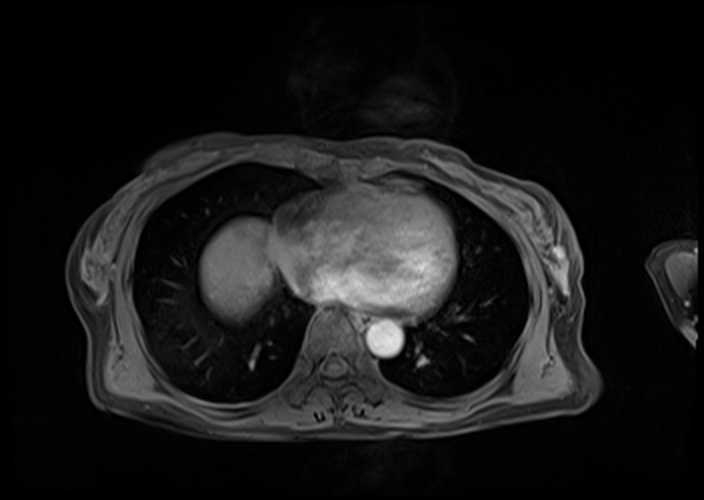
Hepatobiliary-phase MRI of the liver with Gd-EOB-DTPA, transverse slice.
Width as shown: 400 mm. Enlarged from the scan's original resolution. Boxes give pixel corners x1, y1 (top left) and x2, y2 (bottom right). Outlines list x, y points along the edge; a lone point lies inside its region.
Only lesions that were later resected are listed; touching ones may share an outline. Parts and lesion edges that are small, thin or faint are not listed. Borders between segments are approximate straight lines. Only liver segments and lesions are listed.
Segment 7 lies at (228, 304). Segment 8 is seen at (240, 256).